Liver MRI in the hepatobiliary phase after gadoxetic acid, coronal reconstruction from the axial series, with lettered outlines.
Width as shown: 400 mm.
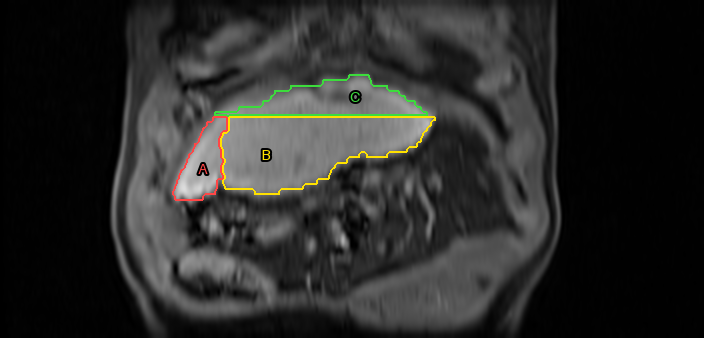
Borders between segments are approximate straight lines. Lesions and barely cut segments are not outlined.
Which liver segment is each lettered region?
A: S4
B: S3
C: S2